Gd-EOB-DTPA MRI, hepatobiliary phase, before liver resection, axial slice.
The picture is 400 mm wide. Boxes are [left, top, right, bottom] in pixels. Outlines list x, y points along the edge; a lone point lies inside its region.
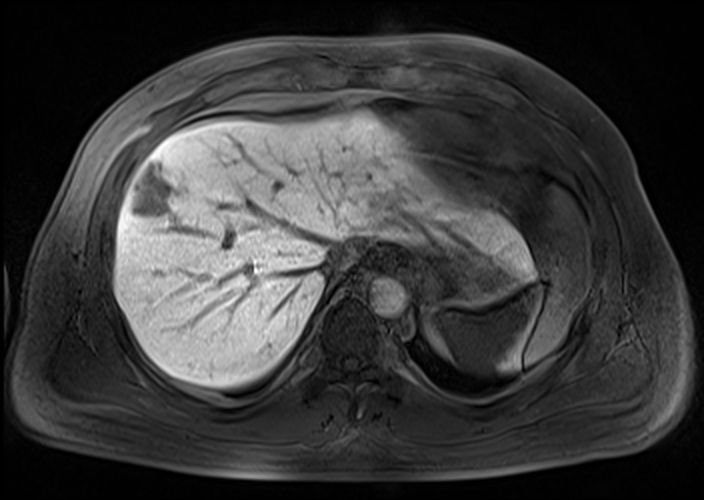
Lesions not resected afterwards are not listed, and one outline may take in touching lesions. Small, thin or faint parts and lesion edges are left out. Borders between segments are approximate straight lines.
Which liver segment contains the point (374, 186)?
Segment 2.
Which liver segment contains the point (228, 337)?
Segment 7.
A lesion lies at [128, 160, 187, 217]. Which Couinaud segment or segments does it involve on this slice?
Segment 8.
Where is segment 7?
Outline 306,268 313,268 323,278 323,287 311,313 279,361 263,375 237,387 198,385 166,371 140,347 122,311 122,306 209,292 238,282.
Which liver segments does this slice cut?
Segments 2, 4, 7 and 8.